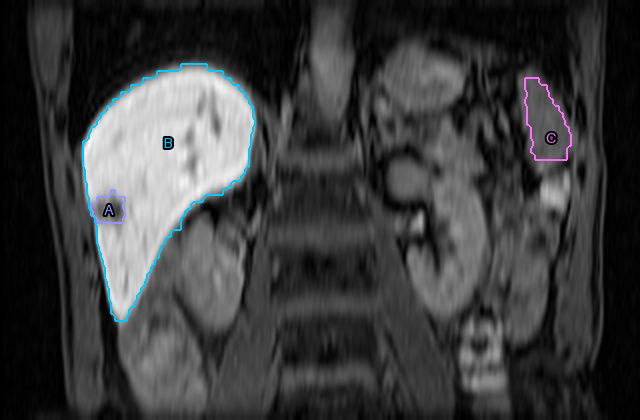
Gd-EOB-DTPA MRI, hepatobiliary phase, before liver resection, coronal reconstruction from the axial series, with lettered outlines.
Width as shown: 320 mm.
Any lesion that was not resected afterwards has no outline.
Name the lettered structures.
A: focal liver lesion (later resected)
B: liver
C: spleen